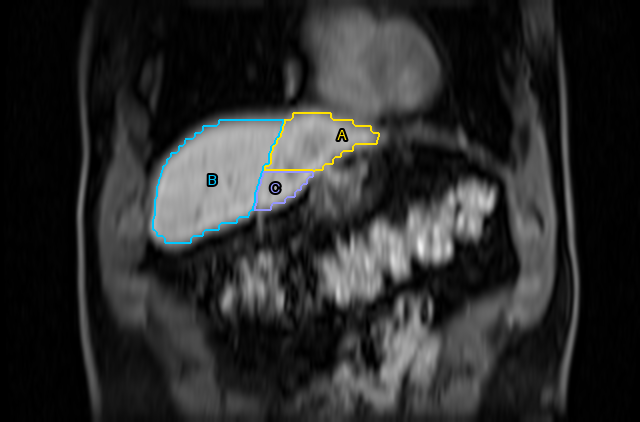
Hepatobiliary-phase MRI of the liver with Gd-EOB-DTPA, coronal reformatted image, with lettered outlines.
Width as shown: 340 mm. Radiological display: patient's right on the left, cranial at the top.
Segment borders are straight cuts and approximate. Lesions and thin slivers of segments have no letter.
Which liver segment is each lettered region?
A: segment II
B: segment IV
C: segment III